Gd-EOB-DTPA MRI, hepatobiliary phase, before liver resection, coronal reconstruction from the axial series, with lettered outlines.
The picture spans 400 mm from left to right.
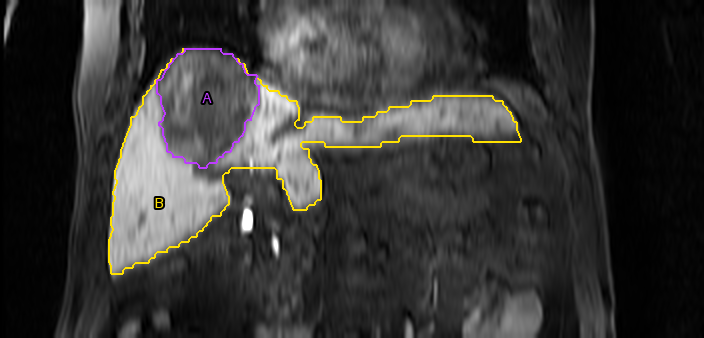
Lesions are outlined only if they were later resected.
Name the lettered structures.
A: liver lesion (later resected)
B: liver